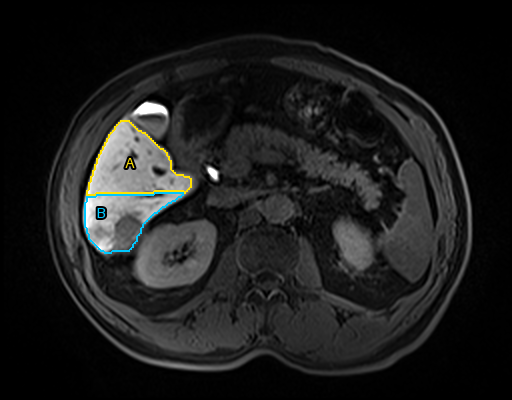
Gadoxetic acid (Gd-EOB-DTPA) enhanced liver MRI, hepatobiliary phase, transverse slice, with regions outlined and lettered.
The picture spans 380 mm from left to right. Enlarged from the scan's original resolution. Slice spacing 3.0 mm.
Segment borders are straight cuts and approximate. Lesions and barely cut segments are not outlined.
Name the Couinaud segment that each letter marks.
A: segment 5
B: segment 6